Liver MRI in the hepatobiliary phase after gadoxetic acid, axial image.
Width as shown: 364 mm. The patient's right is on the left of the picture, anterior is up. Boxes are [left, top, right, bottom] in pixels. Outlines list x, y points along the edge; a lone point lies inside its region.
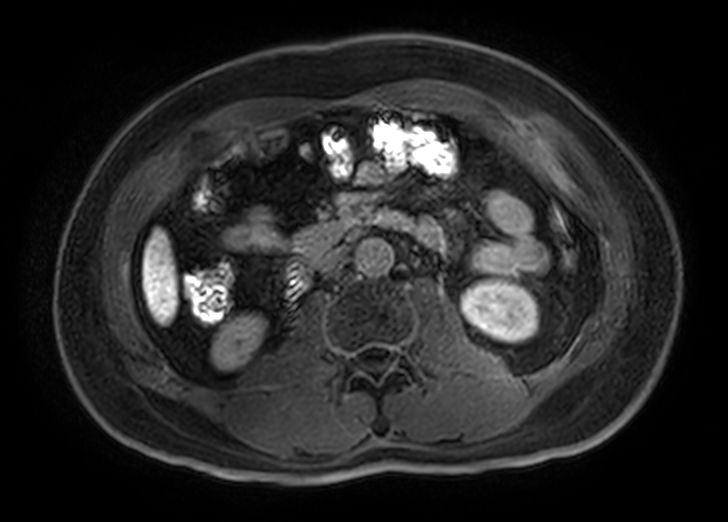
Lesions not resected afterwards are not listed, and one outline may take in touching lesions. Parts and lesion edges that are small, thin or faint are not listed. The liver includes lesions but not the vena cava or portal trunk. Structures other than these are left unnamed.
{"liver": "[144, 230, 175, 321]", "right paraspinal muscle group": "[222, 386, 375, 455]", "left paraspinal muscle group": "[382, 376, 529, 441]"}